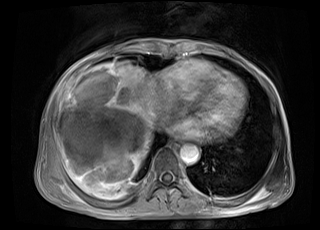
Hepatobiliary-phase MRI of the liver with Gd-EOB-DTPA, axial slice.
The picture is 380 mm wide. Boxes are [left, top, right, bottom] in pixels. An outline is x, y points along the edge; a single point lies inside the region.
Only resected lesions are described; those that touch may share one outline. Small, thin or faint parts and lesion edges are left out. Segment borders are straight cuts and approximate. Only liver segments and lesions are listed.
{"segment VII (right posterior section, superior)": "(102, 155)", "segment VIII (right anterior section, superior)": "(121, 90)", "focal liver lesion": "[58, 61, 159, 199]; located in segments VII and VIII; measuring 167 mm on this slice; hypointense relative to the liver"}